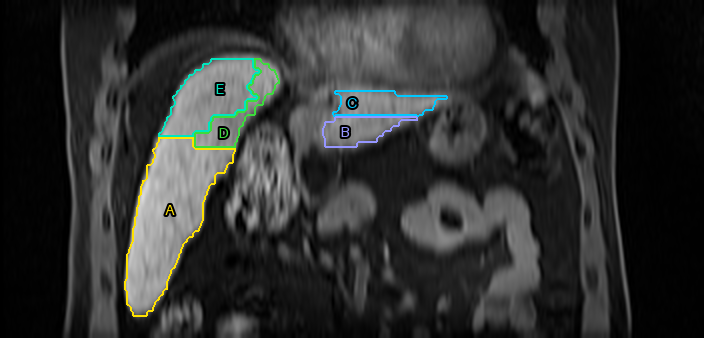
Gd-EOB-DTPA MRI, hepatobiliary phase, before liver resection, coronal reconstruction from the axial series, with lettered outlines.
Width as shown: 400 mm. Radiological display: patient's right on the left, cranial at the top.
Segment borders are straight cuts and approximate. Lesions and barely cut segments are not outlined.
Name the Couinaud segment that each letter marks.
A: Couinaud segment V
B: Couinaud segment III
C: Couinaud segment II
D: Couinaud segment IV
E: Couinaud segment VIII